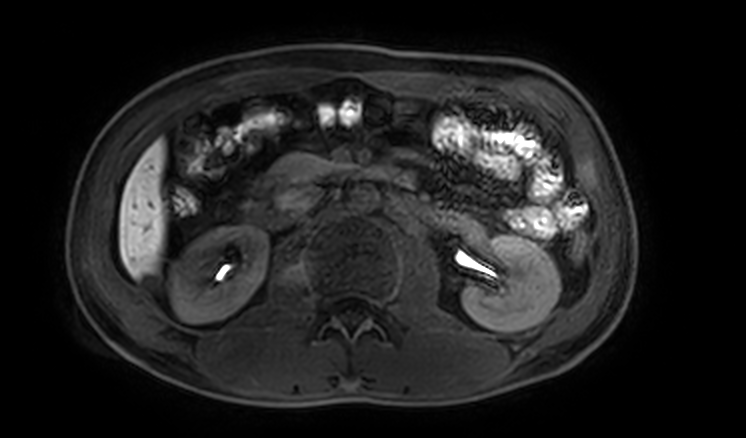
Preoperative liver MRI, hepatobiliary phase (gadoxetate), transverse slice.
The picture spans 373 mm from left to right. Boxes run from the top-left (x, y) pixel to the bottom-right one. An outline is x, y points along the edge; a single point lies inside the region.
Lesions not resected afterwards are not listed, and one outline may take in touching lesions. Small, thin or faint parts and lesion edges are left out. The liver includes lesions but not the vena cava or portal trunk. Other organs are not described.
The liver occupies (120, 140) to (163, 289). The right paraspinal musculature occupies (198, 324) to (347, 391). The left paraspinal musculature lies at (356, 328) to (507, 395). Lesion: (140, 274) to (159, 289), measuring 10 mm on this slice, hypointense relative to the liver.